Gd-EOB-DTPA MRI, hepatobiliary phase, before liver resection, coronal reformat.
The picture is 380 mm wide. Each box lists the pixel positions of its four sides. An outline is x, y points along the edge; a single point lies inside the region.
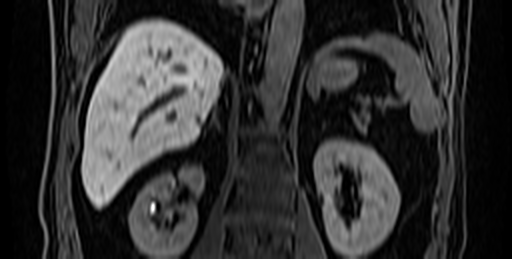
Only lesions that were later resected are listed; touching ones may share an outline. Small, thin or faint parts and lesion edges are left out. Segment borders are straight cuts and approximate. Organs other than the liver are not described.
S5 occupies outline (87, 113) (166, 113) (164, 121) (175, 121) (178, 117) (192, 125) (199, 136) (184, 149) (166, 149) (154, 161) (137, 169) (103, 209) (96, 209) (84, 189) (82, 176). S6 occupies outline (177, 113) (204, 113) (205, 116) (201, 122) (199, 133) (196, 132) (192, 124) (188, 124) (186, 120) (180, 120) (180, 118) (176, 116). S7 is seen at outline (159, 24) (178, 24) (202, 36) (203, 43) (215, 49) (223, 61) (211, 112) (180, 112) (176, 108) (176, 94) (170, 87) (178, 83) (176, 69) (164, 51) (166, 45) (154, 39). S8 lies at outline (153, 16) (167, 21) (153, 29) (153, 39) (165, 45) (163, 51) (171, 57) (177, 83) (169, 87) (175, 94) (175, 108) (179, 112) (88, 112) (94, 86) (120, 43) (120, 33) (131, 24) (151, 20).
No resected lesion lies on this slice.